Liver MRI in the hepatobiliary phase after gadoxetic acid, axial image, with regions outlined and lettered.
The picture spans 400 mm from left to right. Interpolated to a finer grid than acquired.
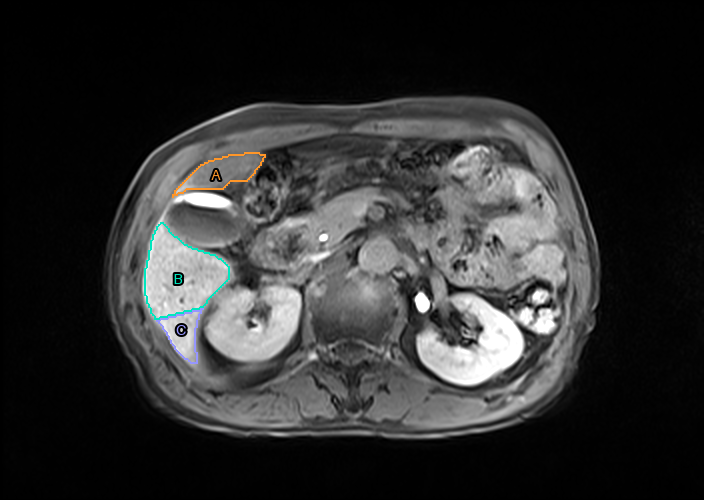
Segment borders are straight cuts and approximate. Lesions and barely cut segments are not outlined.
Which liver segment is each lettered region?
A: segment IV (left medial section)
B: segment V (right anterior section, inferior)
C: segment VI (right posterior section, inferior)